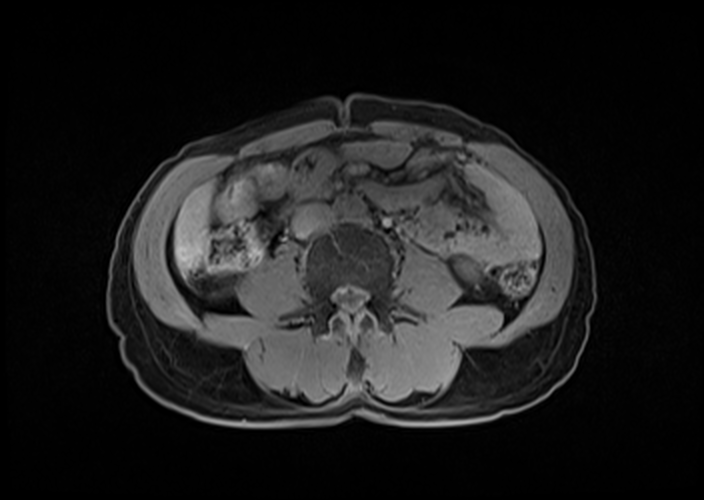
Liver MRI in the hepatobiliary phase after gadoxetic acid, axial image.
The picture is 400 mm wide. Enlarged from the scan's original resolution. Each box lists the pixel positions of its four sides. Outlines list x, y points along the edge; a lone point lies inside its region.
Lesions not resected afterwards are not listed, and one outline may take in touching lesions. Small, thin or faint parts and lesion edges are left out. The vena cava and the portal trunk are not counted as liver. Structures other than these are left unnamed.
Liver: outline (200, 186) (211, 186) (209, 229) (205, 247) (193, 269) (180, 271) (176, 263) (174, 230) (188, 198) (195, 194). The right paraspinal musculature occupies outline (296, 328) (309, 328) (312, 340) (329, 336) (347, 350) (347, 363) (343, 366) (339, 387) (321, 399) (312, 399) (303, 391) (292, 393) (287, 387) (266, 385) (248, 365) (252, 346) (276, 332). Left paraspinal musculature: outline (398, 322) (425, 328) (447, 340) (455, 350) (455, 369) (433, 391) (412, 389) (399, 397) (380, 397) (376, 386) (364, 373) (368, 336) (385, 330) (393, 338).
This slice passes through no resected lesion.